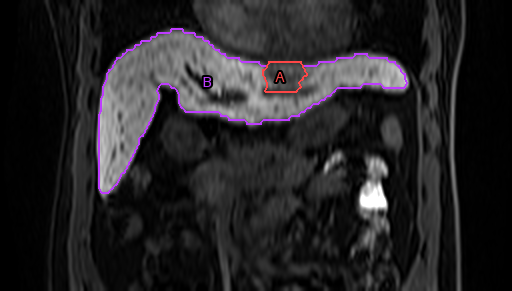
Liver MRI in the hepatobiliary phase after gadoxetic acid, coronal reconstruction from the axial series, with lettered outlines.
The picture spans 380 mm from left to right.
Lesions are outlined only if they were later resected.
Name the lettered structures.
A: hepatic lesion (later resected)
B: liver